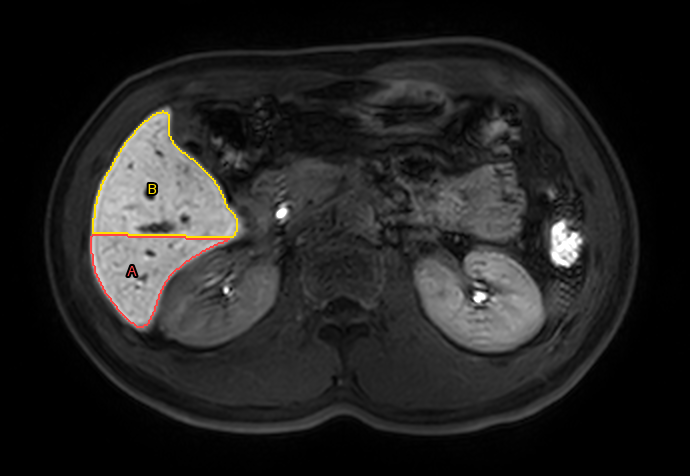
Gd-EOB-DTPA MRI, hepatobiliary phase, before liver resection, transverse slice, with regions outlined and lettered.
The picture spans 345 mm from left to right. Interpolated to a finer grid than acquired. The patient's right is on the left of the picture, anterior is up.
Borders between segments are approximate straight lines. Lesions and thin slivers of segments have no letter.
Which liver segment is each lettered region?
A: segment VI
B: segment V